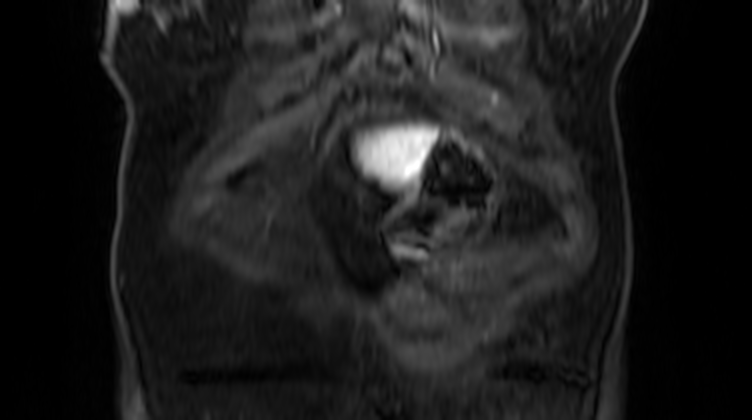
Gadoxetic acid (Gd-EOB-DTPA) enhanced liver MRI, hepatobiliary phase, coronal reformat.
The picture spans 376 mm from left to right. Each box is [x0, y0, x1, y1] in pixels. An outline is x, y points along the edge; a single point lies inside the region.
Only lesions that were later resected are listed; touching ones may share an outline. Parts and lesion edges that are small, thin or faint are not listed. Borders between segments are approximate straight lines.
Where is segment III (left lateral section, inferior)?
Outline 361,140 431,142 413,174 404,183 383,183 376,175 367,175 362,170 356,158 356,149.
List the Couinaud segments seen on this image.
Segments II and III.
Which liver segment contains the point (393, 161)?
Segment III (left lateral section, inferior).